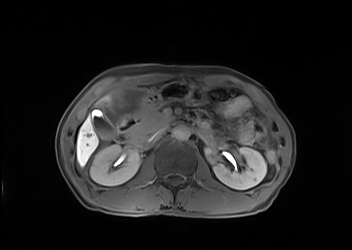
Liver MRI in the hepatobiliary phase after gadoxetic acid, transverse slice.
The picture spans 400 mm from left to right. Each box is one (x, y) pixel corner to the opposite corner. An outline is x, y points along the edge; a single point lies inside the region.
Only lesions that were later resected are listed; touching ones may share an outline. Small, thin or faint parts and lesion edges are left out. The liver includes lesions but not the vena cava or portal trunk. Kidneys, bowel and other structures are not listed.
The liver occupies box (77, 116) to (98, 167) and point (121, 101). The right paraspinal muscle group lies at (100, 188) to (171, 209). The left paraspinal muscle group occupies (177, 189) to (251, 211).
No lesion that was later resected is cut by this slice.